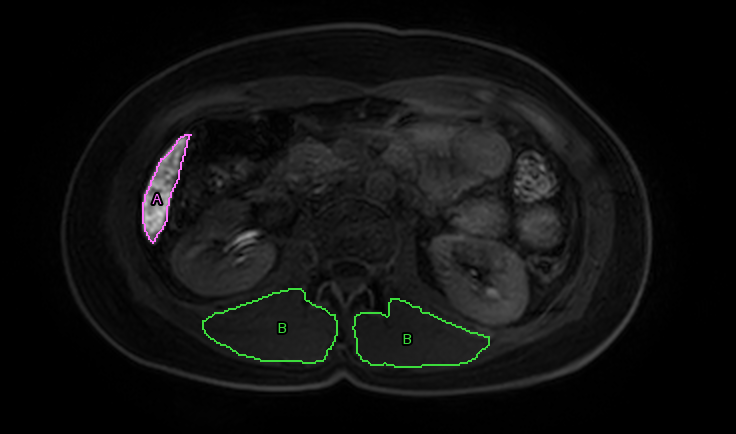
Liver MRI in the hepatobiliary phase after gadoxetic acid, axial slice, with lettered outlines.
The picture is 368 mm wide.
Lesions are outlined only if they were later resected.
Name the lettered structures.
A: liver
B: paraspinal muscle group